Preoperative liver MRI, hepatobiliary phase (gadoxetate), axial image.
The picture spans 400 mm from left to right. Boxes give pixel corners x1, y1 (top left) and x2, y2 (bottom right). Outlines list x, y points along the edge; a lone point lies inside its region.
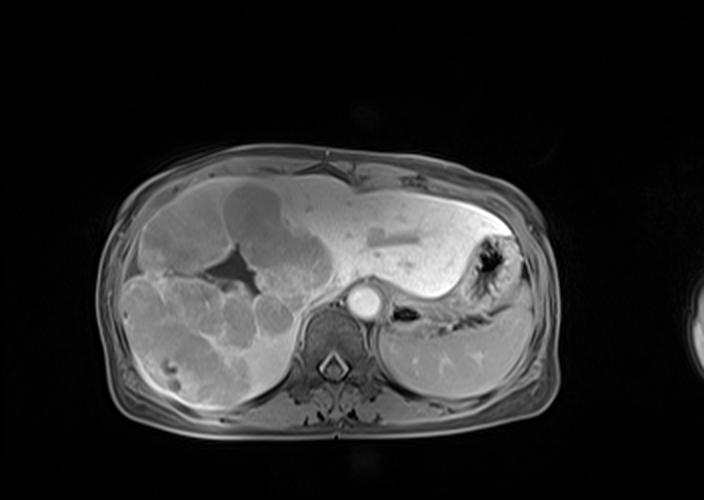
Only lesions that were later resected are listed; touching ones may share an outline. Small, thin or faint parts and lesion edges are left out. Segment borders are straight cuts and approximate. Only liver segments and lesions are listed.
Segment II occupies x1=354 y1=190 x2=511 y2=299. Segment IV: outline 316,176 339,180 358,194 389,190 361,253 353,265 343,271. Segment VII is seen at outline 134,260 143,260 301,312 297,343 283,377 261,393 219,411 192,409 152,389 134,363 120,315 120,290. Segment VIII: outline 220,176 315,176 345,285 329,299 302,313 143,259 134,259 144,226 172,198 204,180. The focal liver lesion lies at x1=120 y1=178 x2=337 y2=411, in segments VII and VIII, longest diameter 136 mm here.